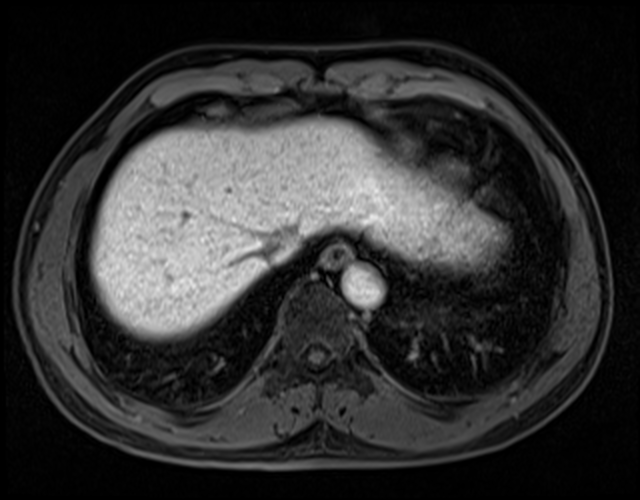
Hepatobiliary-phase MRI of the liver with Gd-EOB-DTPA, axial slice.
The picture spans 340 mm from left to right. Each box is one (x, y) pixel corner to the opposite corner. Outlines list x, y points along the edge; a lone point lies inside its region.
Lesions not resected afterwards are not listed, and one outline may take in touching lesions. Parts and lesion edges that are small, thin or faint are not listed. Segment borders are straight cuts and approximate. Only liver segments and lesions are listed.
Segment 2 lies at outline 318,118 339,120 359,130 390,162 441,190 456,206 485,218 497,230 497,239 473,261 444,261 406,255 378,241 361,227 330,225 298,235 304,122. Segment 4 lies at outline 298,122 303,122 303,151 297,233 293,229 270,231 233,203 140,147 154,136 178,128 233,128 255,132. Segment 7 is seen at outline 252,254 263,262 263,269 241,291 205,321 165,335 142,333 120,321 104,301 94,271 94,266 217,260. Segment 8: outline 136,148 143,148 173,166 267,228 269,233 261,247 241,257 94,265 94,240 104,196 114,174.
No resected lesion lies on this slice.